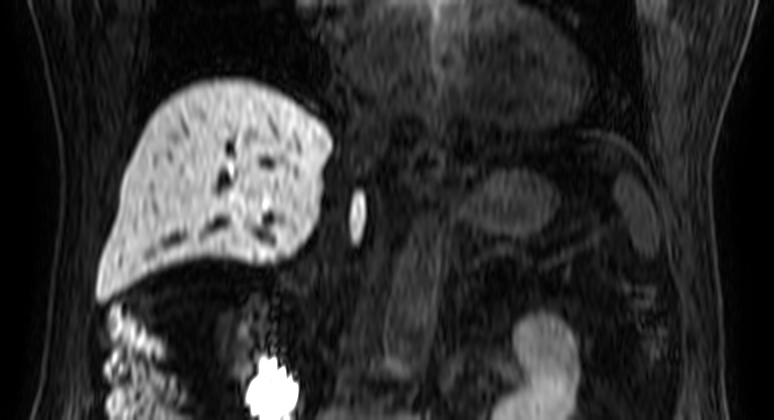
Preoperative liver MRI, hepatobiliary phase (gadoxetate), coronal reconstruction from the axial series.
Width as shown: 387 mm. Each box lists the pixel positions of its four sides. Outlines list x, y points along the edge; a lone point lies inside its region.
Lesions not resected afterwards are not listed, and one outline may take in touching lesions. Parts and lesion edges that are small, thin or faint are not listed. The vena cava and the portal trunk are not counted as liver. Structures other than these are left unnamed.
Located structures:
- Liver: outline (217, 76) (242, 76) (276, 88) (329, 133) (327, 186) (321, 214) (311, 234) (294, 251) (278, 259) (215, 259) (212, 255) (199, 255) (182, 263) (165, 263) (160, 271) (141, 271) (111, 291) (106, 299) (97, 299) (100, 273) (96, 269) (102, 266) (112, 238) (126, 173) (146, 121) (157, 104) (164, 104) (181, 88) and outline (357, 192) (361, 193) (365, 205) (363, 230) (358, 239) (350, 226) (350, 201)
- Spleen: outline (623, 172) (637, 177) (651, 205) (653, 218) (661, 229) (657, 237) (661, 245) (658, 251) (641, 251) (632, 242) (630, 229) (614, 202) (614, 185)
No resected lesion lies on this slice.